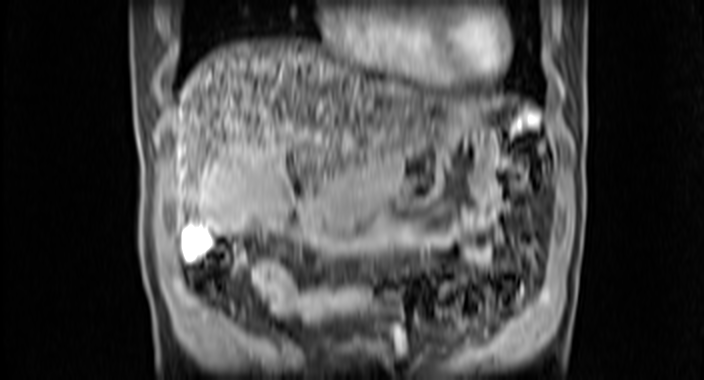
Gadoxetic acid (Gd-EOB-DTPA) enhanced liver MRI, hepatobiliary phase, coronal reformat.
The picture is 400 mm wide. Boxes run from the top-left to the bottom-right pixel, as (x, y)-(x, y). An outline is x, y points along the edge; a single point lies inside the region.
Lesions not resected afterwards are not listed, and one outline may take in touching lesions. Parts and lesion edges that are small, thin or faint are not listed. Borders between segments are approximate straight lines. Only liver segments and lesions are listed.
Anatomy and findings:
- S2: outline (337, 63) (352, 63) (359, 69) (361, 79) (402, 79) (405, 90) (488, 90) (489, 104) (481, 106) (480, 115) (445, 115) (442, 126) (313, 126) (313, 116) (324, 116) (326, 106) (338, 104)
- S3: outline (311, 126) (437, 127) (437, 141) (429, 141) (424, 152) (393, 152) (390, 157) (373, 157) (370, 168) (343, 168) (340, 173) (299, 173) (302, 128)
- S4: outline (231, 42) (308, 42) (339, 80) (337, 104) (301, 128) (299, 167) (290, 152) (283, 159) (289, 215) (250, 231) (213, 231) (198, 205) (176, 205) (174, 188) (180, 91)
- Focal liver lesion: outline (225, 153) (283, 154) (285, 172) (293, 191) (289, 196) (289, 215) (284, 221) (253, 226) (250, 231) (217, 231) (214, 226) (204, 225) (198, 215) (198, 196) (202, 193) (198, 175) (201, 169) (214, 169); in S4; longest diameter 60 mm here